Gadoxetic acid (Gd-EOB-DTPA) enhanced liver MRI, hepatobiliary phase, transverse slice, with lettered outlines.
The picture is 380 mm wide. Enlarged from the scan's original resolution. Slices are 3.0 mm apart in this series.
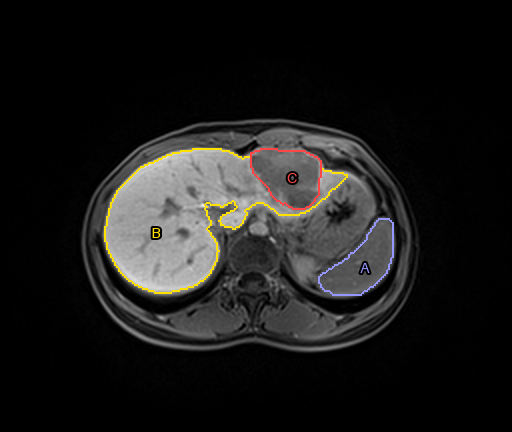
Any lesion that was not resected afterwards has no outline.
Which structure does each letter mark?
A: spleen
B: liver
C: liver lesion (later resected)